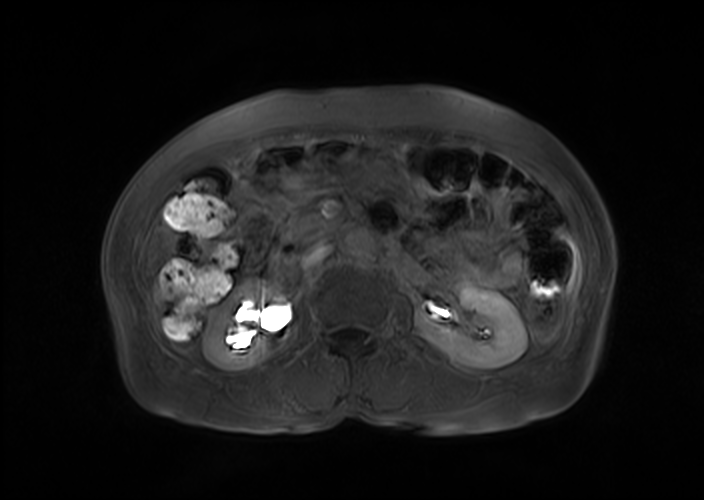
Preoperative liver MRI, hepatobiliary phase (gadoxetate), transverse slice.
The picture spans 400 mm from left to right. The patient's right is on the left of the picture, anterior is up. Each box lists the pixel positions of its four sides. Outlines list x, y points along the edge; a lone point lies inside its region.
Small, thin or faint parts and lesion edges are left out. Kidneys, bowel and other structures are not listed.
The right paraspinal muscle group lies at (315, 385). The left paraspinal muscle group lies at (422, 383).